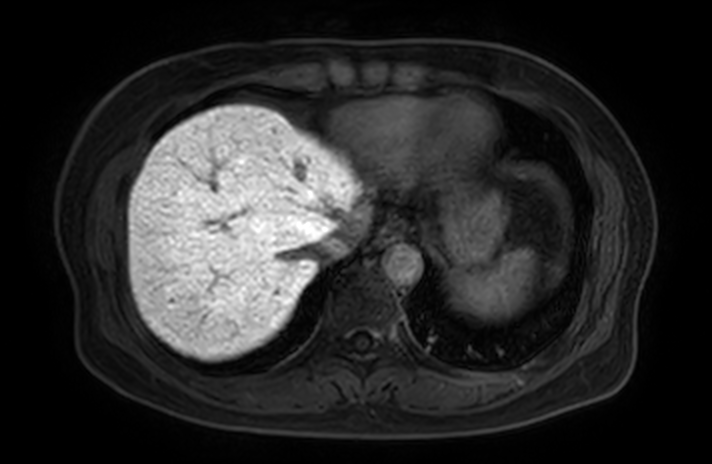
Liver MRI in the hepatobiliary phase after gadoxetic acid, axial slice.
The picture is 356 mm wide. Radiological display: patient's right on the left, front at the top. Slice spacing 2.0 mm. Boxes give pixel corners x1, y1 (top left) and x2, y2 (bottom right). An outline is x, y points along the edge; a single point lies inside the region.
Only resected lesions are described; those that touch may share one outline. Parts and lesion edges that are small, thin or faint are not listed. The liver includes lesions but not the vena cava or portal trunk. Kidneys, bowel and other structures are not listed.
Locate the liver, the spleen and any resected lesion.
The liver is seen at x1=128 y1=106 x2=355 y2=359. The spleen occupies x1=444 y1=250 x2=537 y2=317.
No lesion that was later resected is cut by this slice.